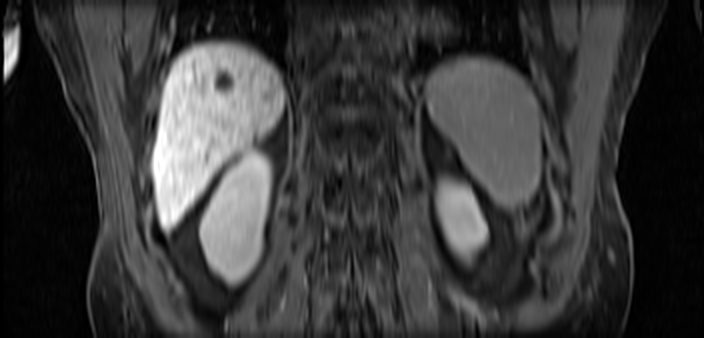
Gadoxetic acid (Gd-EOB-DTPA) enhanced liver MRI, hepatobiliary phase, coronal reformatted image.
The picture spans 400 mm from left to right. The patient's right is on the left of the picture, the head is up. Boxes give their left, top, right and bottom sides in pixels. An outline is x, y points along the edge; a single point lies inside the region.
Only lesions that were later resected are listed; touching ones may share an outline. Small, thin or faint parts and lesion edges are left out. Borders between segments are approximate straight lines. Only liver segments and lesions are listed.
Segment VI occupies outline (159, 116) (276, 116) (277, 120) (258, 142) (245, 147) (237, 157) (229, 157) (207, 180) (205, 188) (183, 212) (177, 225) (165, 231) (158, 220) (156, 186) (150, 167). Segment VII occupies outline (195, 42) (236, 42) (239, 48) (253, 48) (259, 58) (271, 64) (283, 85) (281, 114) (160, 115) (162, 91) (170, 70).
No lesion that was later resected is cut by this slice.